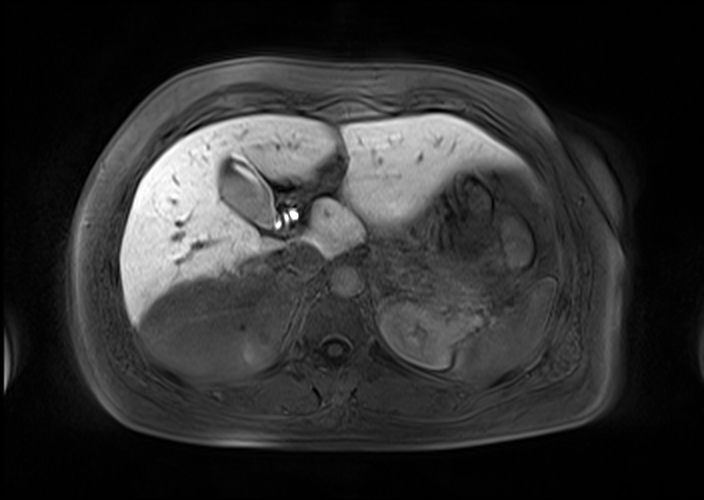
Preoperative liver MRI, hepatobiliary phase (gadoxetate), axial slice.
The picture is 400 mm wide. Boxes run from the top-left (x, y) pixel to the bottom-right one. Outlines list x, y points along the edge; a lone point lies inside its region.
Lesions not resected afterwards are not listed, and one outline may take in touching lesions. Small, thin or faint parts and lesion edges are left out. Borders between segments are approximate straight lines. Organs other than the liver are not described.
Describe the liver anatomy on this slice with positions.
Segment I: (335, 230). Segment III is seen at (394, 165). Segment IV is seen at (279, 145). Segment V is seen at (177, 190). Segment VI lies at (209, 308). The focal liver lesion is seen at (136, 258) to (291, 381), located in segment VI, measuring 89 mm on this slice, hypointense to the surrounding liver.